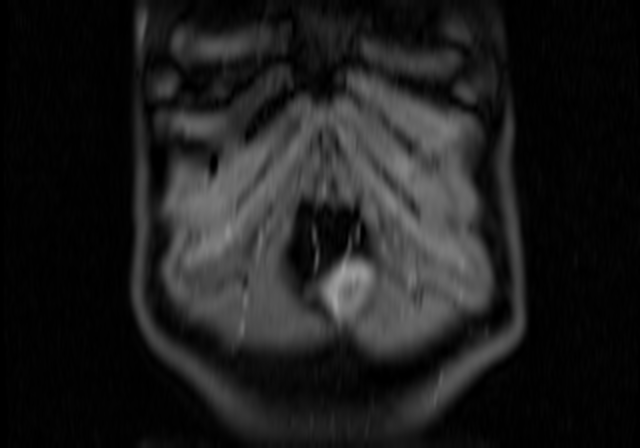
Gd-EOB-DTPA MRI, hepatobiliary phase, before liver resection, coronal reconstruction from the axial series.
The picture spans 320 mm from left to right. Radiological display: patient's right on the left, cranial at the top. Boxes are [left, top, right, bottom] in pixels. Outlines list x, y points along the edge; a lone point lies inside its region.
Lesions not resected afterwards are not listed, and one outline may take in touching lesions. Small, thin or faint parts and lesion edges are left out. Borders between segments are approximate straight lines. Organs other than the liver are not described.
{"segment III (left lateral section, inferior)": "[316, 266, 377, 321]"}